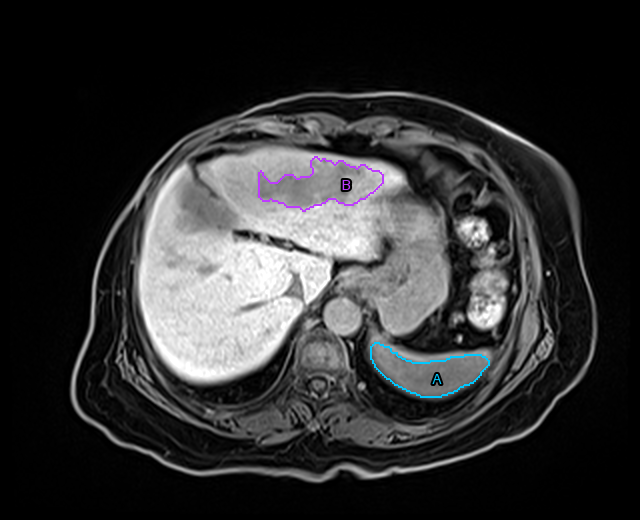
Liver MRI in the hepatobiliary phase after gadoxetic acid, axial image, with regions outlined and lettered.
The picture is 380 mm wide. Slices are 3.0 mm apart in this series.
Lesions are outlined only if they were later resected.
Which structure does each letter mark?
A: spleen
B: liver lesion (later resected)